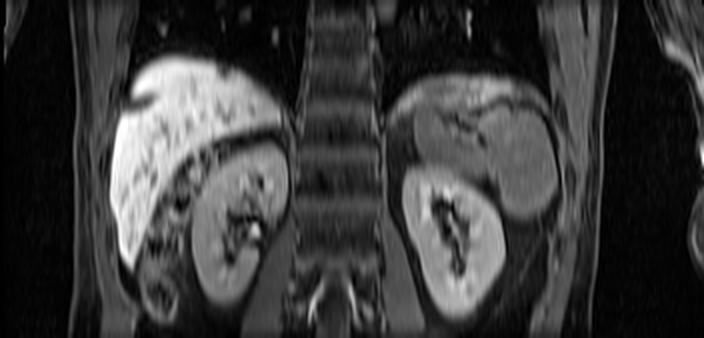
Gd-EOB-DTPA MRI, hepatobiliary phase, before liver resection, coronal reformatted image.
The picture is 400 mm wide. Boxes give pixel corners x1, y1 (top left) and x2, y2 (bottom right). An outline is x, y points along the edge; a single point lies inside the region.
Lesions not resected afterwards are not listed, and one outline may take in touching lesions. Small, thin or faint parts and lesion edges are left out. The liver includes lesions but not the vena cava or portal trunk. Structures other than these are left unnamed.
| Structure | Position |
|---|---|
| liver | outline 155,58 216,58 219,63 230,63 271,96 279,107 279,120 274,126 241,131 238,136 221,136 210,147 197,147 183,159 171,183 159,191 155,215 149,217 133,273 129,274 118,252 116,217 110,209 114,143 124,114 118,107 132,98 140,70 |
| spleen | outline 423,111 439,117 455,148 471,153 492,151 486,122 493,111 532,111 551,143 549,199 530,216 509,210 494,157 479,159 492,168 427,168 416,146 |
No lesion that was later resected is cut by this slice.